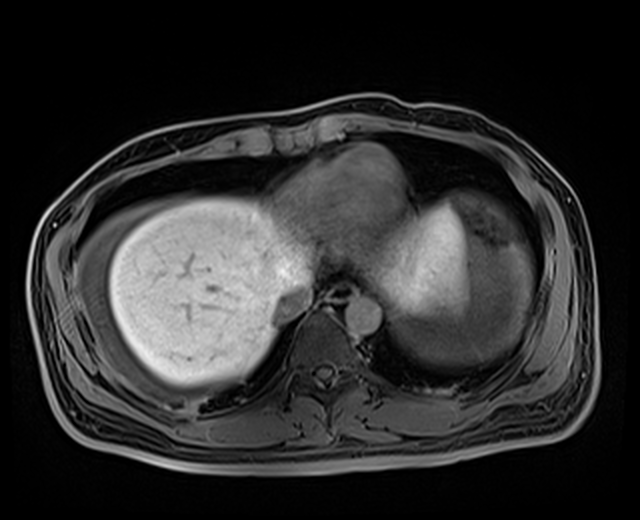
Preoperative liver MRI, hepatobiliary phase (gadoxetate), transverse slice.
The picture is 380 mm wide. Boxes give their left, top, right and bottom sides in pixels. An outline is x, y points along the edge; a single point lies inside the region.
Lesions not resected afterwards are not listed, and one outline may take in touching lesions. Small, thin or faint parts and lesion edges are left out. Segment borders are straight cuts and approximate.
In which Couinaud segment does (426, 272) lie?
Segment II (left lateral section, superior).
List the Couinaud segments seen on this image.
Segments II, IV, VII and VIII.
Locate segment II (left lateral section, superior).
left=380, top=208, right=467, bottom=311.